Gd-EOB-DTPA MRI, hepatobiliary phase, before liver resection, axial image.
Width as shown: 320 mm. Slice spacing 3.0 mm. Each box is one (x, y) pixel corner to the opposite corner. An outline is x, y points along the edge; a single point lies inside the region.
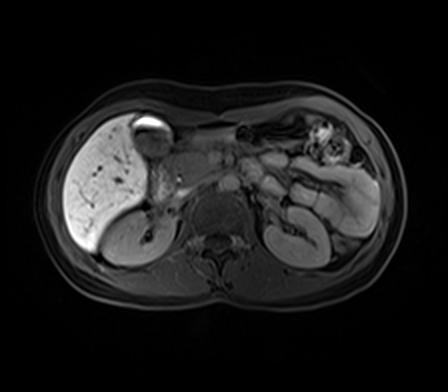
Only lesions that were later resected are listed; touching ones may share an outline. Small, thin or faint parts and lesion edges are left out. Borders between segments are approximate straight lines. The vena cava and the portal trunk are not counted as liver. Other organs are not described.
The liver lies at (64, 116) to (145, 249). The right back muscle group (paraspinal) is seen at (118, 258) to (213, 297). Left back muscle group (paraspinal): (224, 254) to (329, 301).